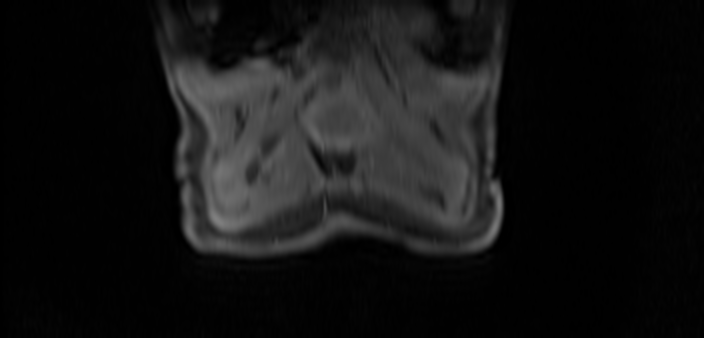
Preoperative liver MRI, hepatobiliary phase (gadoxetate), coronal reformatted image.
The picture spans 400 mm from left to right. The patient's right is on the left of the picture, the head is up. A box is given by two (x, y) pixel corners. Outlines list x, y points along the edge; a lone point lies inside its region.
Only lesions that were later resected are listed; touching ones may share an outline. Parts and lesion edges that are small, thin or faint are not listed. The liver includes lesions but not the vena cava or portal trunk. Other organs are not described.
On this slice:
- Liver: (339, 120)